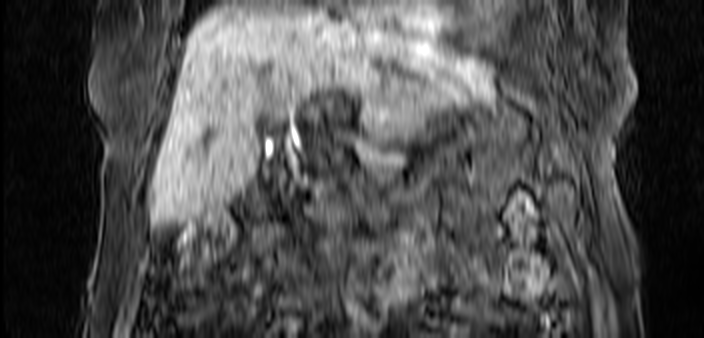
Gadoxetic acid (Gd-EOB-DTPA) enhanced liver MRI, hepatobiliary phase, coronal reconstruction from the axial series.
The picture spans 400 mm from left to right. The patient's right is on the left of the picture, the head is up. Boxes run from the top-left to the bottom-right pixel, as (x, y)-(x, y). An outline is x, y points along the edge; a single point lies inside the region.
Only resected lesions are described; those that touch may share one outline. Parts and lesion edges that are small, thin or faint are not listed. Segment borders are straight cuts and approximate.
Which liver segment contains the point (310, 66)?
Segment 4.
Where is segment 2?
Outline (323, 21) (344, 21) (346, 26) (380, 26) (387, 37) (436, 42) (437, 53) (468, 53) (471, 58) (491, 64) (491, 83) (495, 88) (489, 94) (348, 94) (352, 85) (342, 51) (346, 43) (340, 36) (329, 36).
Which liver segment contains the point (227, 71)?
Segment 8.
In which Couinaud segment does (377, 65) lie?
Segment 2.
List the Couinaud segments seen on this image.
Segments 1, 2, 3, 4, 5 and 8.
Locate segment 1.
Outline (361, 137) (372, 137) (375, 143) (381, 143) (385, 153) (389, 148) (399, 149) (403, 162) (398, 179) (371, 179) (364, 172) (356, 151) (356, 143).